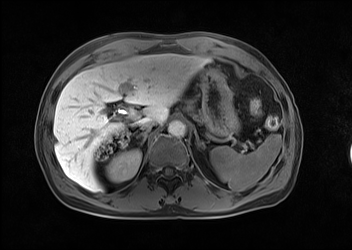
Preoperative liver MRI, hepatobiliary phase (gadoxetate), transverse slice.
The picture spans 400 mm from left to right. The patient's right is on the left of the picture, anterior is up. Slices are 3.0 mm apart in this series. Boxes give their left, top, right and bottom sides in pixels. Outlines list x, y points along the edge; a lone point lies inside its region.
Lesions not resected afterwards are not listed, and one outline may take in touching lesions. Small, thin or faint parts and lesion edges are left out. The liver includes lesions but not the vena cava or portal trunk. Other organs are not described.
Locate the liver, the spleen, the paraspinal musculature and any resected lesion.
Liver: outline (168, 53) (211, 57) (211, 61) (185, 85) (161, 125) (137, 124) (144, 117) (145, 106) (139, 103) (127, 103) (122, 97) (102, 103) (100, 114) (122, 123) (122, 128) (95, 149) (94, 174) (104, 191) (87, 190) (63, 172) (54, 150) (55, 109) (63, 89) (79, 72) (99, 65). The spleen is seen at outline (271, 135) (279, 136) (279, 151) (259, 178) (245, 185) (243, 188) (230, 187) (227, 180) (221, 179) (221, 175) (216, 171) (211, 161) (211, 152) (214, 149) (228, 147) (237, 155) (248, 156) (256, 152). Right paraspinal musculature: outline (145, 179) (147, 180) (149, 190) (154, 191) (156, 188) (162, 188) (165, 191) (165, 195) (159, 200) (160, 207) (149, 208) (143, 206) (138, 208) (121, 208) (111, 204) (116, 199) (126, 197). Left paraspinal musculature: left=173, top=179, right=230, bottom=208.
No lesion that was later resected is cut by this slice.